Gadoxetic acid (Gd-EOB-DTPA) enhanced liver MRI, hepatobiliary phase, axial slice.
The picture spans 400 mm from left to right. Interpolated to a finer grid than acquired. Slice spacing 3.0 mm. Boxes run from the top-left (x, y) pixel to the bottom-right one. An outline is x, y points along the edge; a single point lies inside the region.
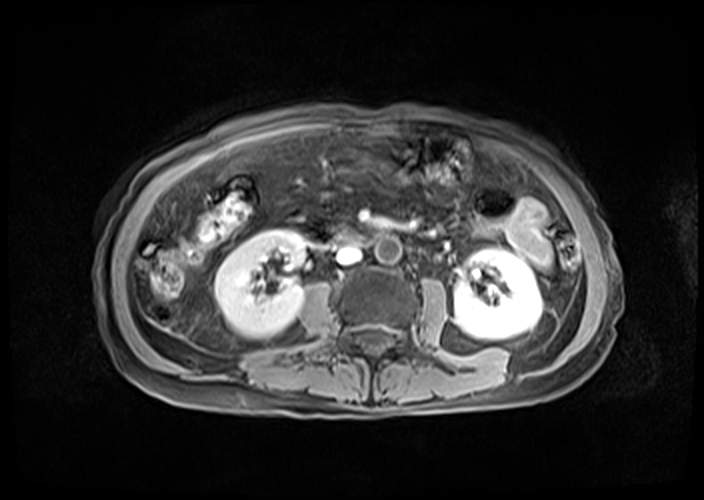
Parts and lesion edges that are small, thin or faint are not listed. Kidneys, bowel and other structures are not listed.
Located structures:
- Right back muscle group (paraspinal): (252, 362) to (363, 401)
- Left back muscle group (paraspinal): (382, 364) to (505, 401)